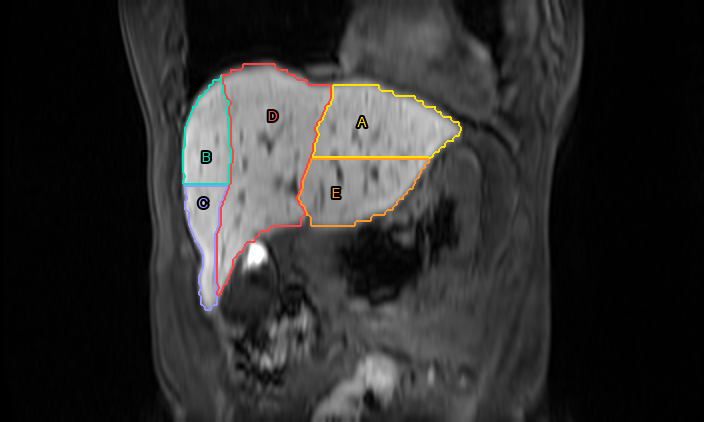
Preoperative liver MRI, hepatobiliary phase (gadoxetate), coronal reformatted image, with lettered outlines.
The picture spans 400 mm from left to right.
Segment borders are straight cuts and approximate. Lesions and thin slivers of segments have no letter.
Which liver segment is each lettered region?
A: segment 2
B: segment 8
C: segment 5
D: segment 4
E: segment 3